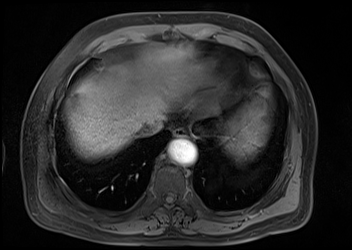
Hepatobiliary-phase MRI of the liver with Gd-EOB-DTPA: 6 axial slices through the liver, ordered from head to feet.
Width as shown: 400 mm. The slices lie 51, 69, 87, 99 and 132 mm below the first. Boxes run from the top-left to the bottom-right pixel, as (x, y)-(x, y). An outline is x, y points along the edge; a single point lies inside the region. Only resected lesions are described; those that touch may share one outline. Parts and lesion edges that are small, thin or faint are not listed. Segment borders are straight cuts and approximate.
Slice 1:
Shows S2, S4, S7 and S8.
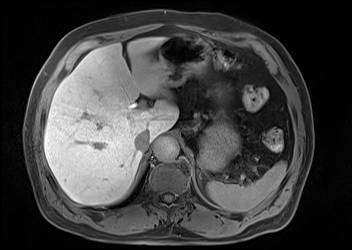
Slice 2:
Shows S1, S3, S4, S7 and S8.
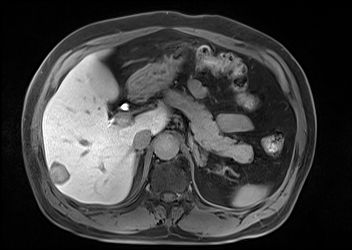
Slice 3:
Shows S1, S4, S5 and S6. Lesion at (49, 161)-(70, 185), located in S6, longest diameter 30 mm here, hypointense relative to the liver.
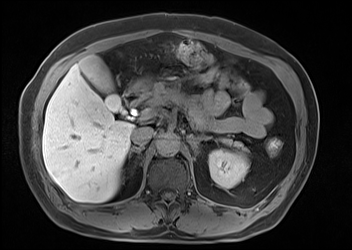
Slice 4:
Shows S5 and S6.
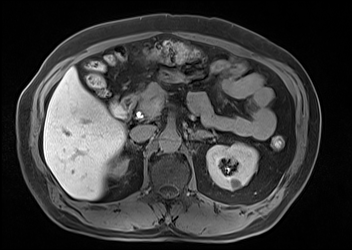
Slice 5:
Shows S5 and S6.
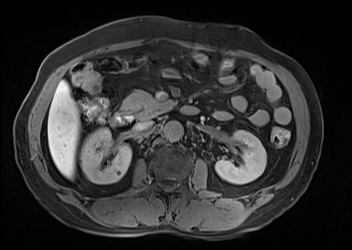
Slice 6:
Shows S5 and S6.
Overall: lesion in S6, up to 30 mm across; later resected.